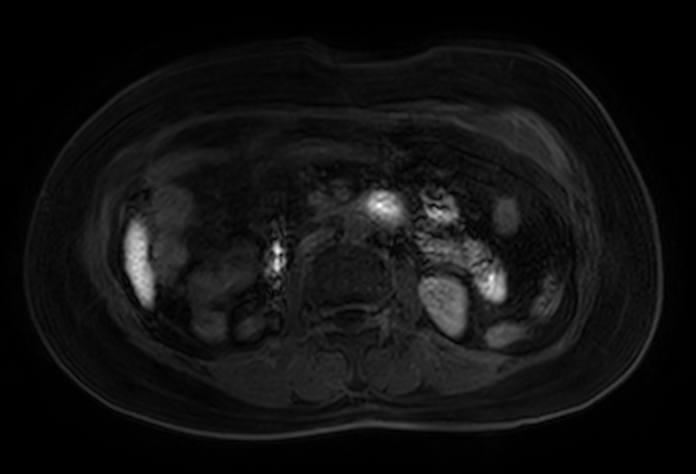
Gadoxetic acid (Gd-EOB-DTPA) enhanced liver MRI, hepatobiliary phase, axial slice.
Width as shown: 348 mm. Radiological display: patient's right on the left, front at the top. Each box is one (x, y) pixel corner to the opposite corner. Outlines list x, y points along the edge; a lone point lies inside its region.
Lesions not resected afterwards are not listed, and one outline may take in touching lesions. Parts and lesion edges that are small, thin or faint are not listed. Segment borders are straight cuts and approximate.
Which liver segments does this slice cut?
S6.
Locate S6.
Outline 128,250 136,254 143,254 143,259 145,260 145,265 147,266 149,277 151,278 151,297 147,301 144,301 140,297 136,289 136,284 130,275 130,270 128,269.